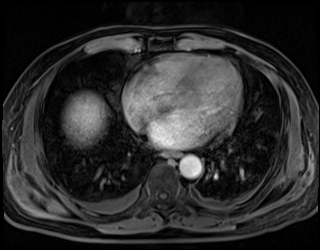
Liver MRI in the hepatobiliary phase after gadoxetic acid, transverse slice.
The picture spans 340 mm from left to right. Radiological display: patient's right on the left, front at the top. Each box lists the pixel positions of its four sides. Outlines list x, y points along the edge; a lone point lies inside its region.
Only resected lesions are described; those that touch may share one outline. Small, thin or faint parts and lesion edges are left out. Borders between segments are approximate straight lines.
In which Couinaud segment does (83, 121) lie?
S8.
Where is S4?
Outline (88, 95) (93, 96) (95, 98) (96, 98) (97, 100) (100, 103) (100, 105) (101, 106) (101, 111) (100, 112) (98, 111) (96, 109) (89, 106) (87, 104) (78, 100) (78, 99) (80, 97) (87, 96).
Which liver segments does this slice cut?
S4 and S8.